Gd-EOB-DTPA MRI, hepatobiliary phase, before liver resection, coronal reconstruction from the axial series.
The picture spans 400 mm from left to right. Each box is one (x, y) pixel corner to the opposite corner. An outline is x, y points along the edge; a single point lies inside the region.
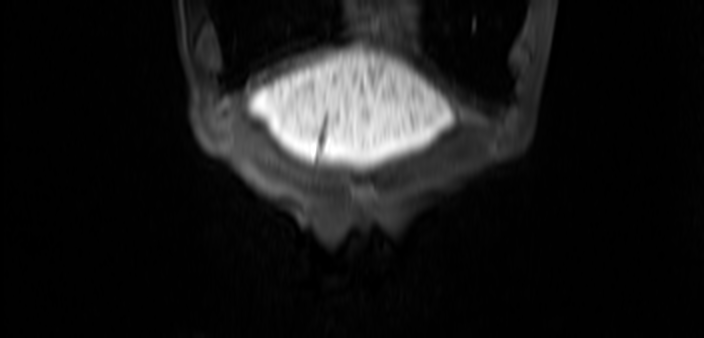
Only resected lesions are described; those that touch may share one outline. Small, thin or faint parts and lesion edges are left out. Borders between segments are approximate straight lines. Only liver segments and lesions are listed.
Couinaud segment II: outline 356,48 402,53 411,72 432,79 445,91 447,99 340,99 342,91 350,88 358,72. Couinaud segment III lies at outline 335,100 450,100 449,109 457,112 457,125 449,126 445,135 437,136 434,142 422,142 420,152 381,157 378,163 321,163 320,159 324,157 322,132 330,125. Couinaud segment IV is seen at outline 340,48 355,48 353,83 333,101 329,125 319,133 319,151 300,157 283,142 275,142 260,125 264,117 252,114 252,96 279,74 302,69 305,63 320,63 327,53 338,53.